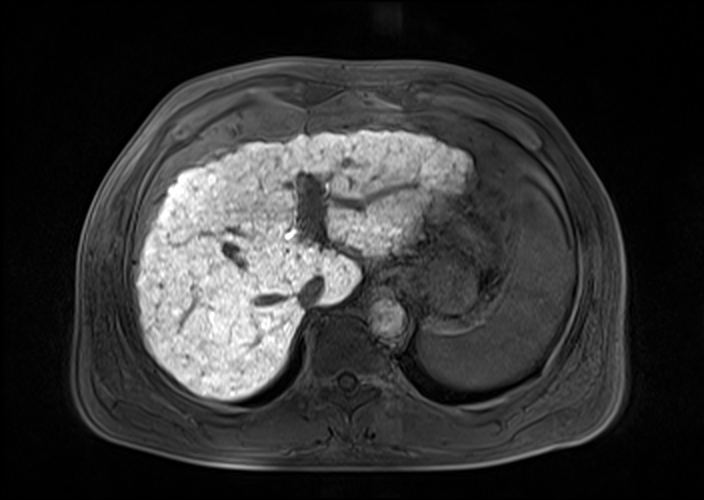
Gd-EOB-DTPA MRI, hepatobiliary phase, before liver resection, axial slice.
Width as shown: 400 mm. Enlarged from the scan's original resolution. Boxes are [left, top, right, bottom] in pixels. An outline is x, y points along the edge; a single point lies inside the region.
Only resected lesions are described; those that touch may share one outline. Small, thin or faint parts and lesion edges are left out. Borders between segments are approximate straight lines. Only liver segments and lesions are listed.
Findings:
- Segment I: [312, 250, 363, 305]
- Segment II: [302, 128, 471, 257]
- Segment IV: outline 300,134 317,244 317,253 311,261 307,255 263,229 176,185 188,170 203,168 246,144 287,142
- Segment VII: [142, 298, 301, 401]
- Segment VIII: outline 172,186 183,188 307,256 315,272 309,283 300,287 295,297 285,299 140,309 138,278 142,244
No resected lesion lies on this slice.